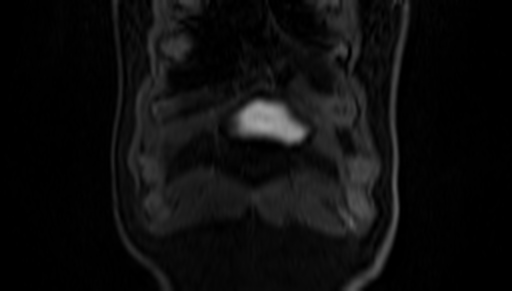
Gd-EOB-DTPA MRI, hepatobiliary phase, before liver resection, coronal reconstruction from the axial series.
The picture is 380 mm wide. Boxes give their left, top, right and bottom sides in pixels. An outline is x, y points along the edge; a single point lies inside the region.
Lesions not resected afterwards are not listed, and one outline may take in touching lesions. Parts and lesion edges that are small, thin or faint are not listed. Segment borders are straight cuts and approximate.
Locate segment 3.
Outline (257, 101) (262, 101) (265, 105) (280, 105) (287, 116) (296, 125) (301, 126) (303, 136) (299, 140) (280, 140) (278, 136) (254, 136) (252, 132) (238, 132) (236, 118) (243, 109).
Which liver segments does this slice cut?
Segment 3.
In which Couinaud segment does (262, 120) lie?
Segment 3.